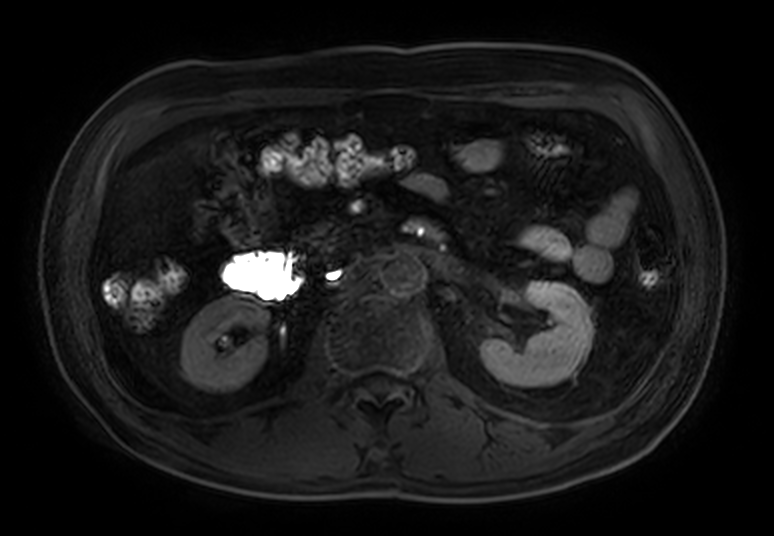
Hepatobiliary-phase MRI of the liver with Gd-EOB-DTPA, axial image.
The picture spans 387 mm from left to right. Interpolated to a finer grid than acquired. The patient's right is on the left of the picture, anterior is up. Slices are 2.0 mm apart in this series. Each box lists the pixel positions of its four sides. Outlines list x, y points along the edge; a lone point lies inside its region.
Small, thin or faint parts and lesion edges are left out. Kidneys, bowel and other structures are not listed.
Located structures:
- Right back muscle group (paraspinal): left=210, top=402, right=369, bottom=477
- Left back muscle group (paraspinal): left=388, top=382, right=549, bottom=477